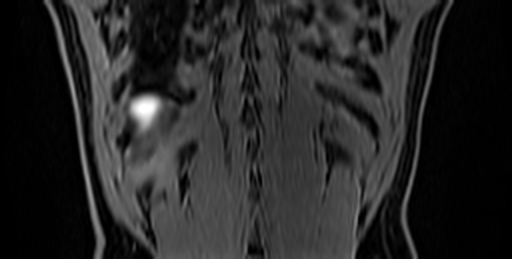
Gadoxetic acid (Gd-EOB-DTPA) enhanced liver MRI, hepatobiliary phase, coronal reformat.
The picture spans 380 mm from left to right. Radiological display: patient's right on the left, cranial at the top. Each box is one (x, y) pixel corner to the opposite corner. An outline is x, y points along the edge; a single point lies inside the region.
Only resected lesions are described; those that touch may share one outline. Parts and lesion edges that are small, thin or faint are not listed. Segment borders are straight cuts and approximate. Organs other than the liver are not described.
Segment VI occupies outline 135,105 154,105 155,108 147,120 142,120 140,114 136,112 134,108.
No resected lesion lies on this slice.